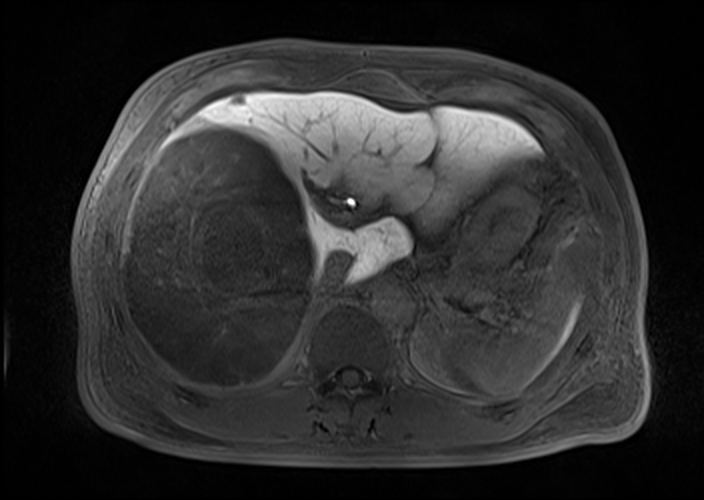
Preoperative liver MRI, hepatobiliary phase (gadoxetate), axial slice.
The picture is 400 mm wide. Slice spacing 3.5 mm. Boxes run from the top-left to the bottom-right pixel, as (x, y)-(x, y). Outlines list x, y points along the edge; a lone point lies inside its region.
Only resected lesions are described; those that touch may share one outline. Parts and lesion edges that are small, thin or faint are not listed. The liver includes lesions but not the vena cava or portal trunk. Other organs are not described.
The liver lies at outline (256, 90) (339, 90) (394, 112) (495, 112) (545, 153) (502, 165) (433, 233) (394, 209) (389, 193) (302, 173) (324, 222) (353, 232) (397, 218) (411, 253) (346, 283) (356, 256) (328, 249) (285, 371) (259, 389) (208, 391) (168, 371) (138, 337) (118, 285) (122, 238) (162, 140) (194, 110) and point (574, 314). The spleen lies at outline (556, 278) (571, 284) (573, 305) (551, 355) (515, 387) (482, 387) (458, 365) (458, 346) (463, 346) (466, 338) (493, 342) (502, 334) (519, 332) (536, 317) (540, 300). Liver lesion: outline (210, 124) (243, 126) (277, 148) (299, 180) (321, 252) (315, 297) (289, 365) (275, 381) (251, 391) (204, 389) (154, 359) (126, 313) (118, 285) (120, 256) (130, 233) (136, 192) (160, 148), 154 mm across on this slice, hypointense relative to the liver.